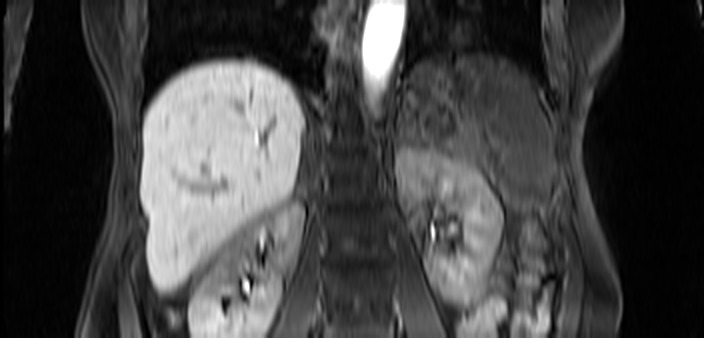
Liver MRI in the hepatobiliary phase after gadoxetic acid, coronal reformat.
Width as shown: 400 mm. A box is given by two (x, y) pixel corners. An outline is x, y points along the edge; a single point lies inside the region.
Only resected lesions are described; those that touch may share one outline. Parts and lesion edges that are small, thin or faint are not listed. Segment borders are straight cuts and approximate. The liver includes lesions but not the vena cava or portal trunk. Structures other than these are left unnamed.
The liver is seen at outline (223, 58) (266, 63) (279, 79) (287, 80) (303, 117) (297, 172) (286, 200) (257, 210) (246, 226) (225, 237) (215, 252) (191, 268) (177, 289) (163, 295) (150, 278) (146, 252) (150, 217) (140, 194) (146, 117) (166, 85) (185, 69) (196, 69) (199, 63) (220, 63). The spleen occupies outline (479, 63) (512, 63) (529, 80) (529, 88) (545, 112) (551, 143) (548, 189) (531, 189) (528, 184) (517, 184) (506, 172) (504, 133) (494, 130) (484, 101) (470, 98) (478, 91) (465, 89) (460, 83) (462, 75) (474, 74).
No resected lesion lies on this slice.